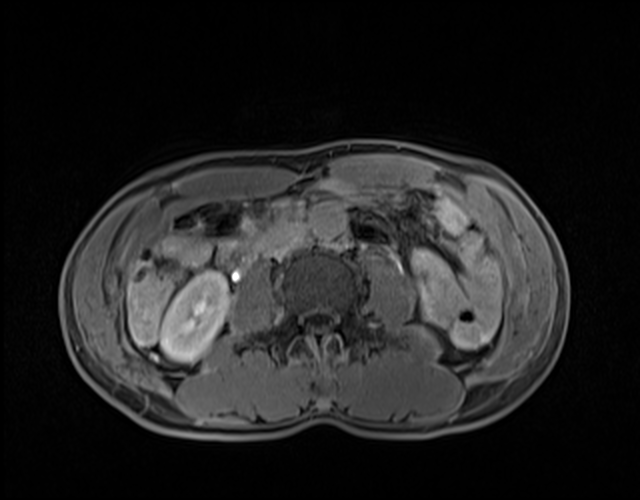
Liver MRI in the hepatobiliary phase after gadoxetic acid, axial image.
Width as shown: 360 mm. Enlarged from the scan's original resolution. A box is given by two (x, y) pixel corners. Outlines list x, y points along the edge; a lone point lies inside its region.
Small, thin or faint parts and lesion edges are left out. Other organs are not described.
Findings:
- Right paraspinal muscle group (erector spinae): outline (246, 354) (263, 354) (276, 368) (287, 366) (292, 358) (305, 358) (311, 372) (307, 382) (307, 405) (289, 417) (262, 419) (235, 411) (217, 415) (190, 413) (178, 403) (178, 390) (186, 380) (217, 372)
- Left paraspinal muscle group (erector spinae): outline (344, 350) (351, 354) (350, 364) (365, 362) (382, 350) (397, 350) (443, 366) (463, 384) (459, 403) (449, 411) (429, 415) (418, 415) (411, 409) (389, 415) (354, 413) (340, 403) (340, 382) (330, 373) (330, 364)